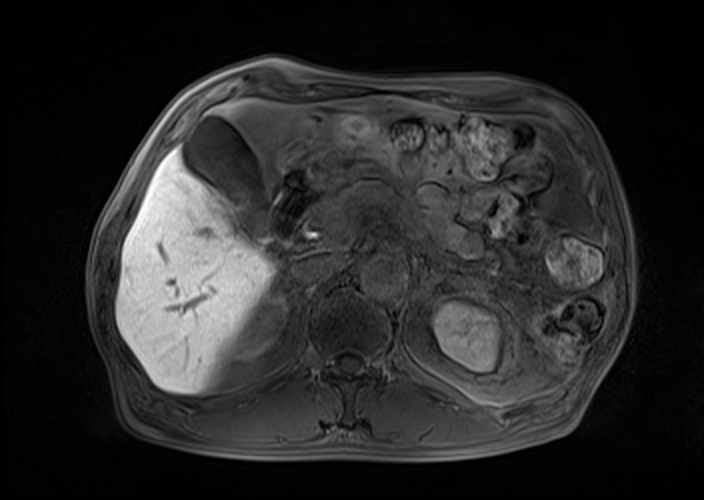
Preoperative liver MRI, hepatobiliary phase (gadoxetate), transverse slice.
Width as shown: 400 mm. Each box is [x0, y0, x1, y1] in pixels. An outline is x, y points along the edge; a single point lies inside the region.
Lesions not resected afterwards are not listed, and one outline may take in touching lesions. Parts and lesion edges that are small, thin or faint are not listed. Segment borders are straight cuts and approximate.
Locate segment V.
Outline 174,146 181,146 185,169 196,180 201,180 209,199 215,200 227,216 231,237 273,266 269,283 120,283 124,238 136,219 150,178.
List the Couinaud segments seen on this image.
Segments V and VI.
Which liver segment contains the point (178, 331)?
Segment VI.
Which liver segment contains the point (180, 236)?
Segment V.